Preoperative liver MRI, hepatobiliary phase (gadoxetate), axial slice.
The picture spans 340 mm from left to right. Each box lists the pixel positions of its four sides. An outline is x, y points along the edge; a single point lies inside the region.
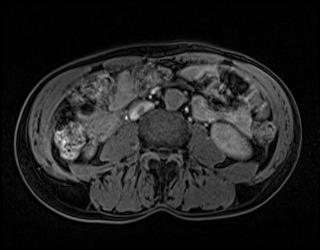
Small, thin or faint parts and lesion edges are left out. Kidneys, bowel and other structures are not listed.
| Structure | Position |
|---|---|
| right back muscle group (paraspinal) | left=89, top=171, right=153, bottom=211 |
| left back muscle group (paraspinal) | left=168, top=178, right=235, bottom=209 |